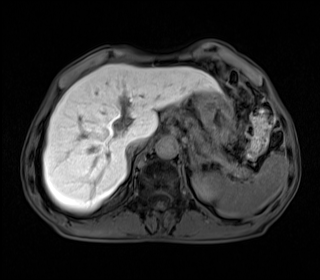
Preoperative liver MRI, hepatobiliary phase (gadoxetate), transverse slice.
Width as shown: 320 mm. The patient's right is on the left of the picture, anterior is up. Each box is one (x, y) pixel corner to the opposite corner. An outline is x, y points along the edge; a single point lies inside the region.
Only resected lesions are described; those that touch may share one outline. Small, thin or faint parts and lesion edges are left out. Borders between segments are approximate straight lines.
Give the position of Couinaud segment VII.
Outline 111,146 125,146 125,174 106,198 84,212 76,212 63,207 51,196 44,177 45,151 95,149.
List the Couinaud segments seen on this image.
Couinaud segments I, III, IV, VII and VIII.
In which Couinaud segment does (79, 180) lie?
Couinaud segment VII.
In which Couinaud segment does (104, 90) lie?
Couinaud segment IV.